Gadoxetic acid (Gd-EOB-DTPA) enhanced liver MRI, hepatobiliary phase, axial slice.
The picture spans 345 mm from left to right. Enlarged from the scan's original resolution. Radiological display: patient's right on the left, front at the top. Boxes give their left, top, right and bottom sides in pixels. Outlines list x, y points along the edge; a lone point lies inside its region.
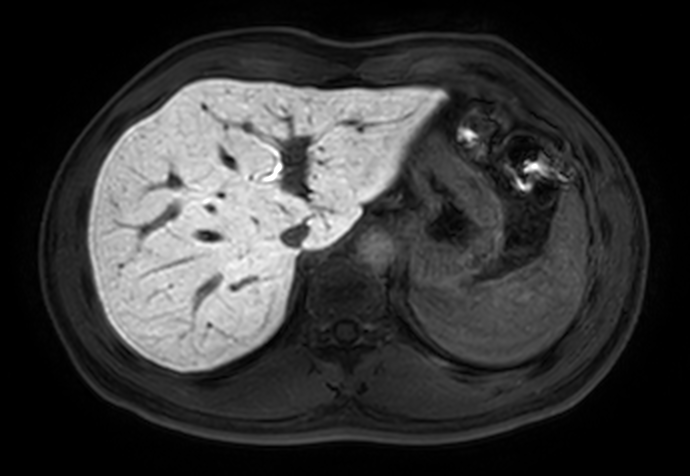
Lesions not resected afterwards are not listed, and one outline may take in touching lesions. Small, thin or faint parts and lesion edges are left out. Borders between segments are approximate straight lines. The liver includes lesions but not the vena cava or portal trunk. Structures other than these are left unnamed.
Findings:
- Liver: outline (202, 80) (316, 90) (425, 88) (441, 97) (405, 142) (393, 177) (361, 204) (341, 237) (308, 249) (303, 223) (281, 234) (295, 259) (279, 325) (233, 359) (205, 369) (174, 369) (142, 355) (110, 323) (94, 279) (88, 222) (98, 174) (122, 134)
- Spleen: outline (568, 190) (575, 192) (585, 220) (585, 277) (569, 317) (551, 337) (529, 353) (488, 359) (460, 353) (426, 331) (414, 309) (414, 292) (471, 292) (529, 268) (550, 247) (552, 226)